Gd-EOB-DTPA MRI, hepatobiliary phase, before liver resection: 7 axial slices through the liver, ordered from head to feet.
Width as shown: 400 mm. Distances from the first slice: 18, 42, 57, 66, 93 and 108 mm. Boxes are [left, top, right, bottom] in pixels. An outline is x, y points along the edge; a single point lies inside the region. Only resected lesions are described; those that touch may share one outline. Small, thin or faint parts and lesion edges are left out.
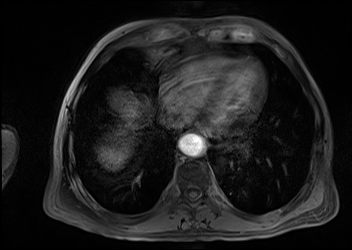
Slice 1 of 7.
Cuts the liver.
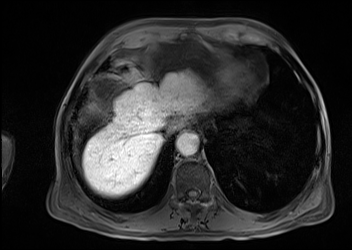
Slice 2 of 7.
Cuts the liver.
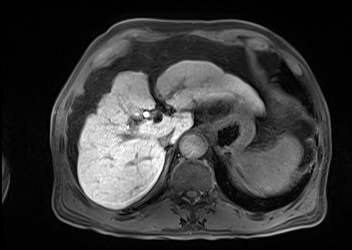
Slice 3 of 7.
Cuts the liver.
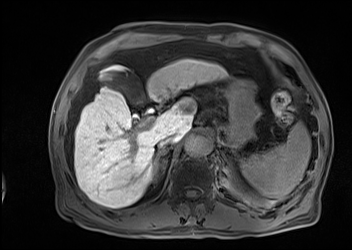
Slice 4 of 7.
Cuts the liver. Hepatic lesion at [177, 97, 197, 115], measuring 25 mm on this slice, hypointense to the surrounding liver.
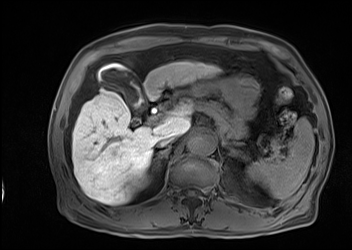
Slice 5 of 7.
Cuts the liver.
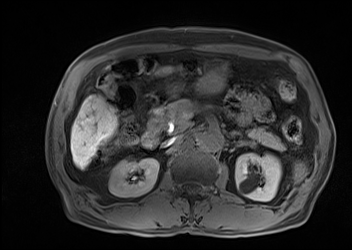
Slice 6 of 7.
Cuts the liver.
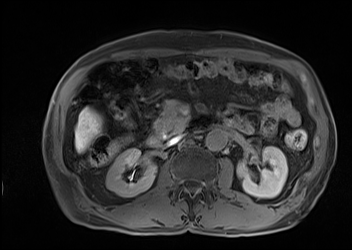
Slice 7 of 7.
Cuts the liver.
Overall: hepatic lesion, up to 25 mm across; later resected. Histology of the resected specimen: hepatocellular carcinoma.